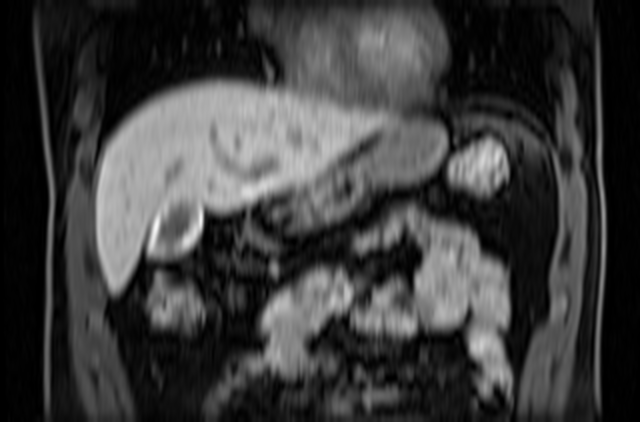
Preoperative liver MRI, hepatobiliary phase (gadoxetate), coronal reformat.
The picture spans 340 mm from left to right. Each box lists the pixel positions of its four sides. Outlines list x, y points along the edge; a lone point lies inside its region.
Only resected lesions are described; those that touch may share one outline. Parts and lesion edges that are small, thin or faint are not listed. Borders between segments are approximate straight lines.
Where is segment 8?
Outline (165, 92) (170, 92) (173, 100) (171, 190) (98, 190) (102, 159) (111, 138) (135, 112) (150, 106) (153, 99) (162, 99).
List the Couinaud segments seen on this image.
Segments 2, 3, 4, 5 and 8.
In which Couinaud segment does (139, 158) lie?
Segment 8.
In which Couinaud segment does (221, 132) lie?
Segment 4.
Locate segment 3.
Outline (269, 171) (316, 171) (317, 176) (311, 177) (308, 184) (289, 184) (286, 190) (264, 190).